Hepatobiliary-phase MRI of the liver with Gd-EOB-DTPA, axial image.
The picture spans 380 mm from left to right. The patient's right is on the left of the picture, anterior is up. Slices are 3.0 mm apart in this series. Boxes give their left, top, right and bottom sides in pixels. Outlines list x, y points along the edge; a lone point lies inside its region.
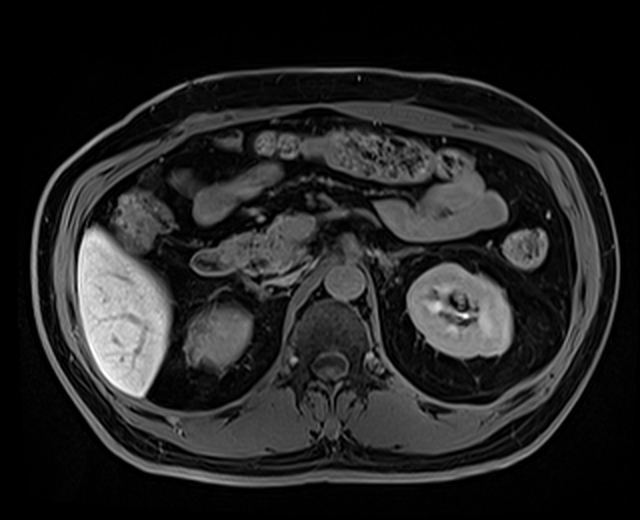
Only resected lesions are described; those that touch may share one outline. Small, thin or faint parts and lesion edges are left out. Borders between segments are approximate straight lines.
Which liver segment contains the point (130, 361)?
Segment 6.
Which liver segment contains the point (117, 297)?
Segment 5.
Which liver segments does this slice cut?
Segments 5 and 6.